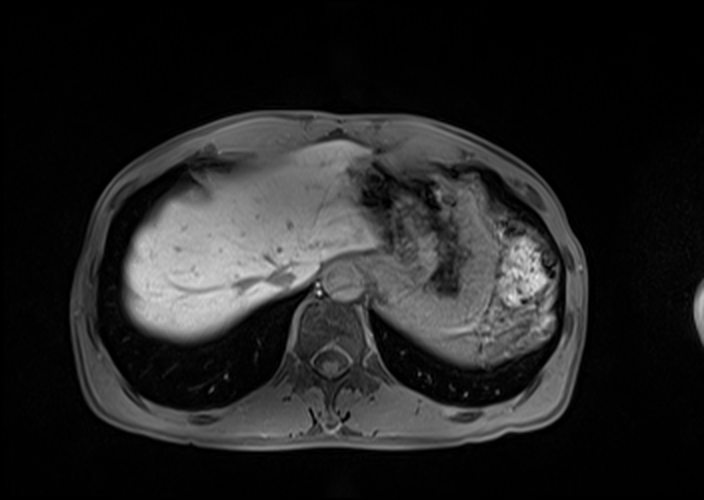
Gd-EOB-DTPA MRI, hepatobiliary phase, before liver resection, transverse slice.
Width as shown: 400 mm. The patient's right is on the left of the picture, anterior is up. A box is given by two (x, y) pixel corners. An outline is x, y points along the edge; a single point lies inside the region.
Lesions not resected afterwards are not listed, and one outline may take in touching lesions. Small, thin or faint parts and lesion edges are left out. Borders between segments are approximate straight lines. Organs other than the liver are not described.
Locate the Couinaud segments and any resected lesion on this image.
Segment I (caudate lobe) occupies (288, 260)-(319, 283). Segment II (left lateral section, superior): (290, 140)-(375, 263). Segment IV (left medial section): outline (286, 158) (291, 166) (297, 208) (297, 261) (278, 265) (198, 200) (207, 198) (222, 180) (233, 180) (277, 166). Segment VII (right posterior section, superior) occupies outline (264, 280) (275, 288) (269, 297) (254, 303) (227, 323) (199, 335) (180, 337) (164, 333) (144, 325) (132, 313) (138, 308). Segment VIII (right anterior section, superior) lies at outline (172, 200) (197, 200) (275, 262) (275, 269) (263, 281) (132, 309) (128, 262) (134, 240).
No lesion that was later resected is cut by this slice.